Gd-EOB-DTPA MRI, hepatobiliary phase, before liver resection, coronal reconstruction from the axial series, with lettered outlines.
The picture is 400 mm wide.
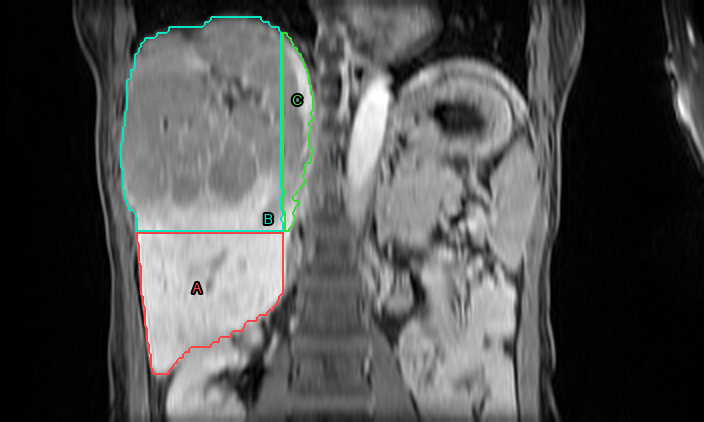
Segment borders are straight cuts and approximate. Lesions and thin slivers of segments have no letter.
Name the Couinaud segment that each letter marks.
A: segment VI
B: segment VII
C: segment VIII